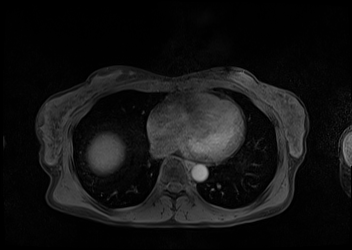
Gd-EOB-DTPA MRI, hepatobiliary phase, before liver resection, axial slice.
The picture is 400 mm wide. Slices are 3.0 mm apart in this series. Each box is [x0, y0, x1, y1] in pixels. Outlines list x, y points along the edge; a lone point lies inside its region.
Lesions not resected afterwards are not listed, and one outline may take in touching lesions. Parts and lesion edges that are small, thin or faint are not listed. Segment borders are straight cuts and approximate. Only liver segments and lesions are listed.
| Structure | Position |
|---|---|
| segment IV (left medial section) | outline 105,135 109,135 117,139 119,139 123,144 118,144 117,143 112,143 111,142 97,140 99,138 |
| segment VIII (right anterior section, superior) | outline 95,141 123,145 124,159 113,171 106,174 99,174 91,168 89,164 89,153 |